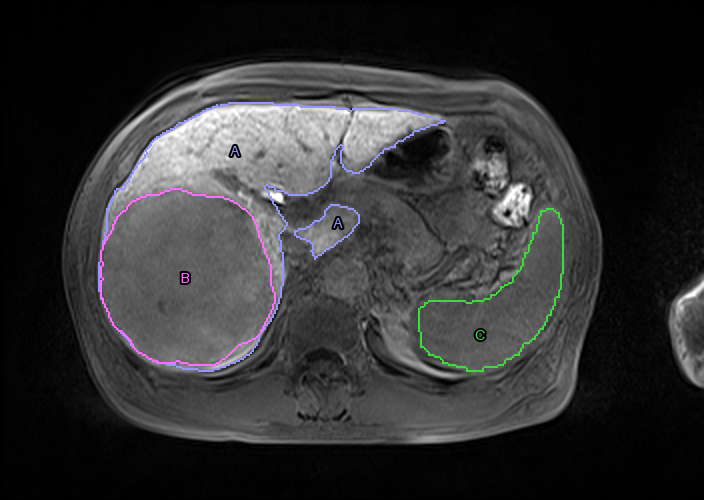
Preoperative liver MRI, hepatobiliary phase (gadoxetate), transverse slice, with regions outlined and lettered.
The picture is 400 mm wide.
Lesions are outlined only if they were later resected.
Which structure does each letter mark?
A: liver
B: hepatic lesion (later resected)
C: spleen